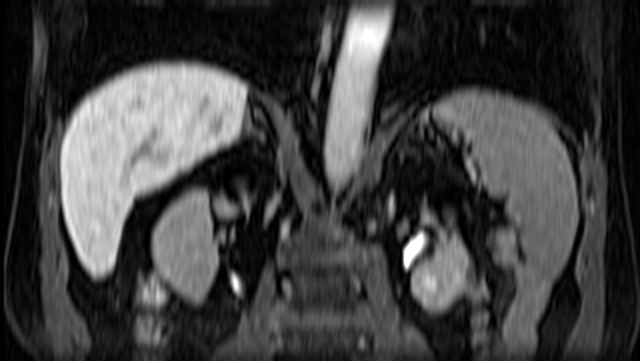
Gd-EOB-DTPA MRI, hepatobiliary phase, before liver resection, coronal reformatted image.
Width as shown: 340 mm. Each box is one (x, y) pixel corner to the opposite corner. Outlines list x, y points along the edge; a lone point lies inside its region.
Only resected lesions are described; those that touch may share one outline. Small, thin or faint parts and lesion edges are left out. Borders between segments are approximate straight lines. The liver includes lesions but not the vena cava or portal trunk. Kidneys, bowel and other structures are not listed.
The liver is seen at (62, 62) to (245, 275). Spleen: outline 461,90 490,90 521,102 553,131 575,193 577,224 564,264 532,263 512,198 486,184 490,176 470,136 446,128 440,108.
This slice passes through no resected lesion.